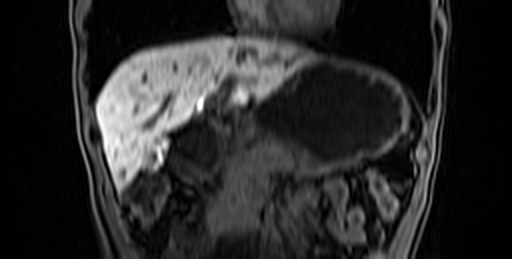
Preoperative liver MRI, hepatobiliary phase (gadoxetate), coronal reformatted image.
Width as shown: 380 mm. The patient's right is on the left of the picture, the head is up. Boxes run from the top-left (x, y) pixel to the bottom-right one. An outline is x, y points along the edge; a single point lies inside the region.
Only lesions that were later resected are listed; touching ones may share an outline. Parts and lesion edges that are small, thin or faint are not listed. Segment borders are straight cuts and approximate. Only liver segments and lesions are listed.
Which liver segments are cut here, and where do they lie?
Couinaud segment II lies at (206, 36) to (321, 88). Couinaud segment III is seen at (228, 89) to (275, 104). Couinaud segment IV is seen at outline 193,36 205,37 205,87 215,91 204,100 193,104 191,108 195,112 189,112 185,120 178,124 180,41 191,40. Couinaud segment V lies at outline 99,113 177,113 177,124 167,128 164,133 158,133 155,144 149,146 137,167 137,176 121,191 121,201 118,197 120,191 116,189 114,179 110,176 112,167 100,140 96,120. Couinaud segment VIII is seen at (94, 40) to (179, 113).
No resected lesion lies on this slice.